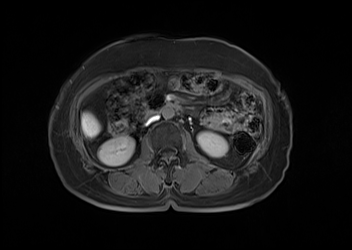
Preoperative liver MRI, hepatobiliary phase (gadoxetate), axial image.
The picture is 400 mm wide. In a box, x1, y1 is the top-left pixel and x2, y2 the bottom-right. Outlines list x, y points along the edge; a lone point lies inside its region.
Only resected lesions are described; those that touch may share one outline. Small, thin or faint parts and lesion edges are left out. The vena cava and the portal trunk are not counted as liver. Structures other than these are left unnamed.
{"liver": "x1=81 y1=110 x2=101 y2=137", "right paraspinal muscle group": "x1=109 y1=165 x2=165 y2=194", "left paraspinal muscle group": "x1=174 y1=163 x2=231 y2=193"}